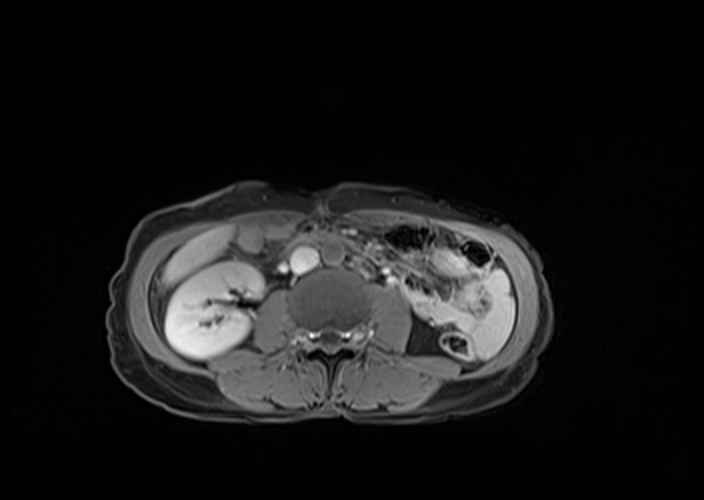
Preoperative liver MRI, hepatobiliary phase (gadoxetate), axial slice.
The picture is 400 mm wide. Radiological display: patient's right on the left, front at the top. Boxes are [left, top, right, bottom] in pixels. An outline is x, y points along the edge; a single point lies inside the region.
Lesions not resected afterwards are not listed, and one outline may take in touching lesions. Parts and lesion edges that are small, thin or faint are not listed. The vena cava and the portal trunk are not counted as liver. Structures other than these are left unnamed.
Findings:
- Liver: outline 218,228 227,228 229,237 223,247 220,247 213,254 213,257 192,267 183,275 180,275 173,283 166,283 162,279 162,272 186,244
- Right paraspinal musculature: [220, 368, 321, 411]
- Left paraspinal musculature: [330, 356, 435, 411]